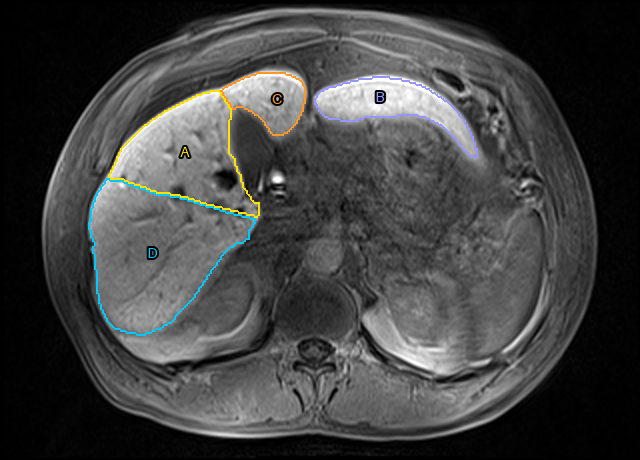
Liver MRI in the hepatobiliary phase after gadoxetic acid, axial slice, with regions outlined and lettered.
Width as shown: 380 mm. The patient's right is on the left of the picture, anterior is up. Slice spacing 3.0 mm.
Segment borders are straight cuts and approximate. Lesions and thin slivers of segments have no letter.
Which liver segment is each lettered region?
A: Couinaud segment V
B: Couinaud segment III
C: Couinaud segment IV
D: Couinaud segment VI